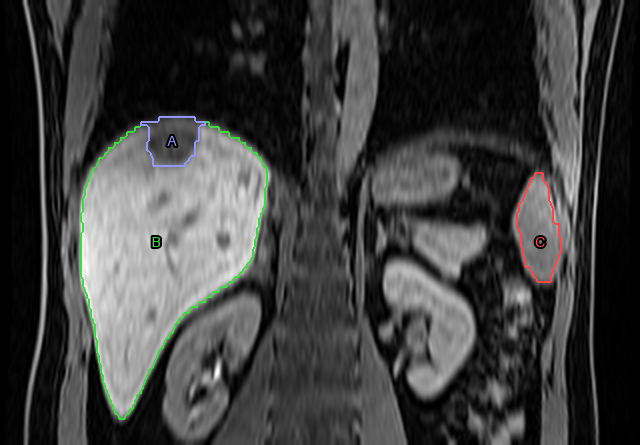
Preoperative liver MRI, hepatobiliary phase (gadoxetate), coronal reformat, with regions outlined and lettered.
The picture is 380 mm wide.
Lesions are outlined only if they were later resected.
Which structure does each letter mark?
A: focal liver lesion (later resected)
B: liver
C: spleen